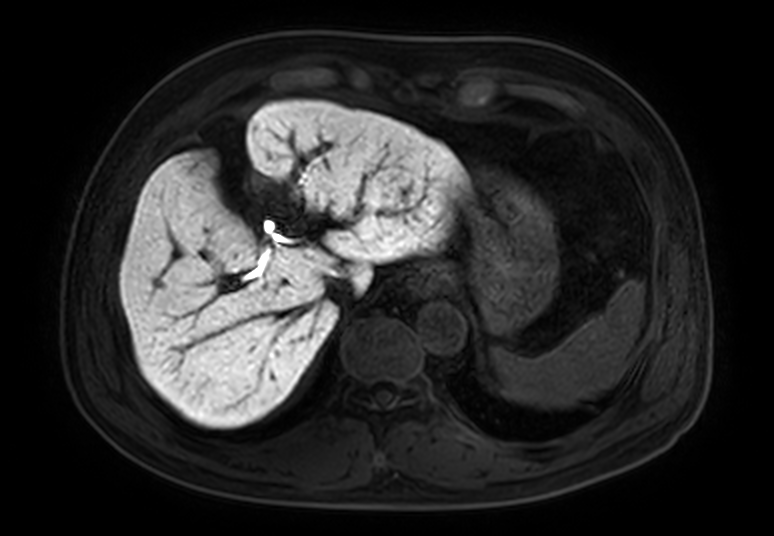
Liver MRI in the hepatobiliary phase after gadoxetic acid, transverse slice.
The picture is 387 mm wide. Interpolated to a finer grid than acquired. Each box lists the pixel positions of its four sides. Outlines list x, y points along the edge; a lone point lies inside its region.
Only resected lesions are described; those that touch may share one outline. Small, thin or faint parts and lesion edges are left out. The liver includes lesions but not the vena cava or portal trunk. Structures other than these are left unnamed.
Liver: left=122, top=102, right=463, bottom=423. The spleen lies at outline (630, 282) (641, 292) (639, 329) (617, 375) (605, 387) (569, 405) (516, 399) (502, 389) (490, 363) (490, 348) (505, 348) (518, 358) (545, 358) (569, 342) (590, 318) (605, 312) (608, 300). Lesion: left=376, top=168, right=447, bottom=237, measuring 40 mm on this slice.